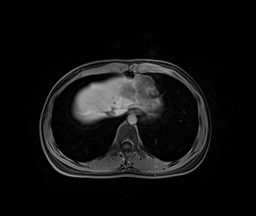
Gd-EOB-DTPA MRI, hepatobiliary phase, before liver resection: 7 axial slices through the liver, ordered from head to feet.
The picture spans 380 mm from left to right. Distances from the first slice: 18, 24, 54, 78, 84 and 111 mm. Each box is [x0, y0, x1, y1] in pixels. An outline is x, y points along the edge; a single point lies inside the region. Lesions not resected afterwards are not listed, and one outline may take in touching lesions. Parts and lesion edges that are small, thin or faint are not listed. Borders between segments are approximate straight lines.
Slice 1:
Seen here: Couinaud segments I, II, IV, VII and VIII. Lesion 1 at [120, 77, 158, 100], lying in Couinaud segment II, longest diameter 58 mm here, hypointense to the surrounding liver.
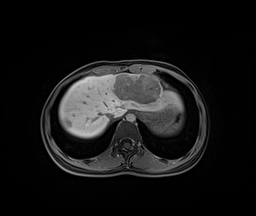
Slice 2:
Seen here: Couinaud segments I, II, IV, VII and VIII. Lesion 1 at [113, 74, 160, 103], in Couinaud segment II with extension into Couinaud segment IV, longest diameter 72 mm here, hypointense relative to the liver. Lesion 2 at [61, 119, 71, 127], in Couinaud segment VII, longest diameter 18 mm here, darker than the surrounding parenchyma.
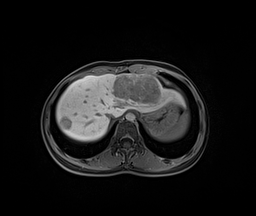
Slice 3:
Seen here: Couinaud segments I, II, IV, VII and VIII. Lesion 1 at [113, 74, 161, 105], located in Couinaud segment II, partly also Couinaud segment IV, longest diameter 74 mm here, hypointense to the surrounding liver. Lesion 2 at [60, 117, 71, 129], located in Couinaud segment VII, measuring 21 mm on this slice, darker than the surrounding parenchyma.
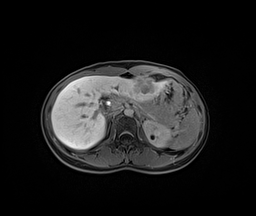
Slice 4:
Seen here: Couinaud segments III, IV, V and VI. Lesion 1 at [133, 76, 153, 94], in Couinaud segment III, longest diameter 36 mm here, hypointense relative to the liver.
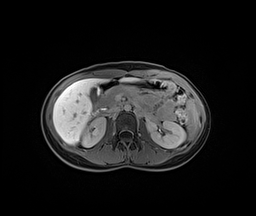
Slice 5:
Seen here: Couinaud segments III, IV, V and VI.
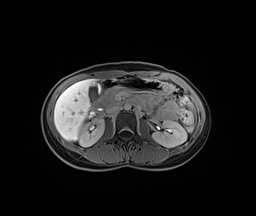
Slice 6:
Seen here: Couinaud segments V and VI.
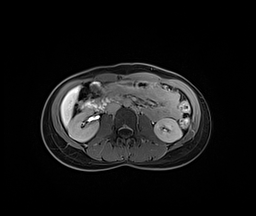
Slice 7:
Seen here: the liver.
Summary: lesion 1 in Couinaud segment II with extension into Couinaud segment III, up to 75 mm across; lesion 2 in Couinaud segment VII, up to 21 mm across; later resected.